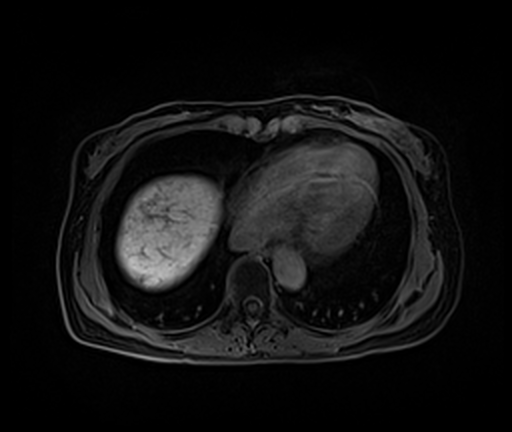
Gadoxetic acid (Gd-EOB-DTPA) enhanced liver MRI, hepatobiliary phase, transverse slice.
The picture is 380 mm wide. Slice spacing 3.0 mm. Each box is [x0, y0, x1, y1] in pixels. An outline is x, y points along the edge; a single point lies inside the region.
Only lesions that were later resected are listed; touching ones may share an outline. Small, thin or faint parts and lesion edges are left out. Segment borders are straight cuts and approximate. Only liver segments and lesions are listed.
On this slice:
- Segment IV (left medial section): outline 170,176 191,176 209,182 219,194 217,219 212,221 200,217 140,193 146,186
- Segment VII (right posterior section, superior): outline 206,244 191,269 177,281 163,287 146,287 138,283 122,265 122,262
- Segment VIII (right anterior section, superior): outline 138,194 215,222 215,231 209,243 131,261 120,261 120,228 130,202